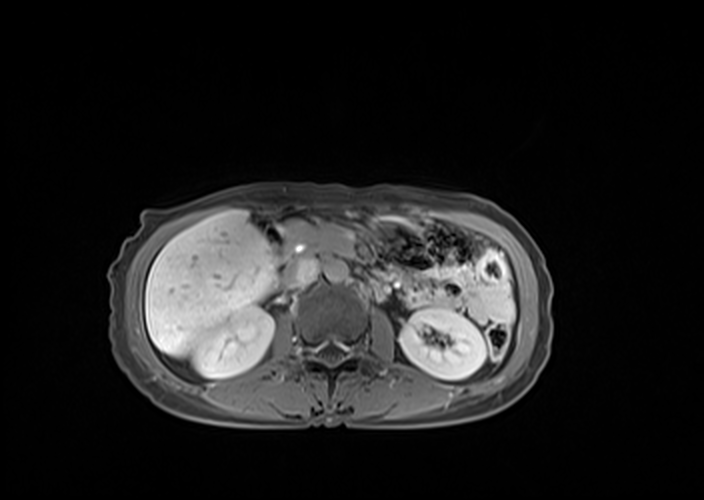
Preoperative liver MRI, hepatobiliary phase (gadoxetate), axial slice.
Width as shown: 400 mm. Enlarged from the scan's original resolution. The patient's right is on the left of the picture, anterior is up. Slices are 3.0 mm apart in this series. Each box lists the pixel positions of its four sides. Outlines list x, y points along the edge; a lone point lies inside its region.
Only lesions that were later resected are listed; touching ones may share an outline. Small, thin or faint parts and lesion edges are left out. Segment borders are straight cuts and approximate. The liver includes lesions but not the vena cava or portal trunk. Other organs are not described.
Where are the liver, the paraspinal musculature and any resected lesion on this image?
The liver lies at left=144, top=210, right=275, bottom=355. Right paraspinal musculature: left=206, top=378, right=325, bottom=417. Left paraspinal musculature: left=334, top=378, right=447, bottom=419.
No resected lesion lies on this slice.